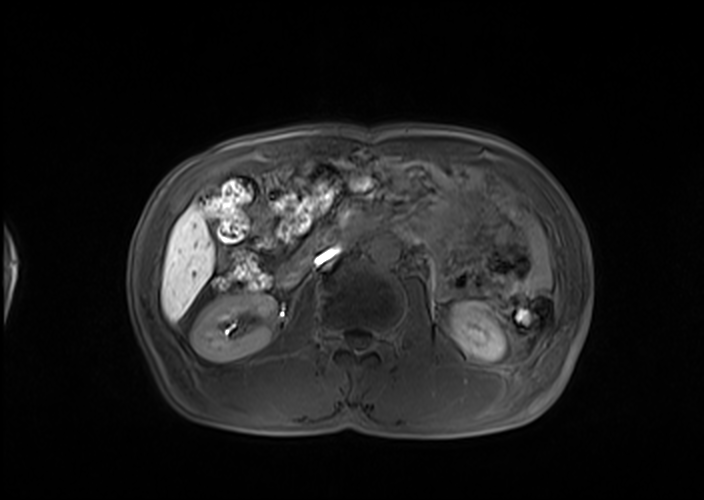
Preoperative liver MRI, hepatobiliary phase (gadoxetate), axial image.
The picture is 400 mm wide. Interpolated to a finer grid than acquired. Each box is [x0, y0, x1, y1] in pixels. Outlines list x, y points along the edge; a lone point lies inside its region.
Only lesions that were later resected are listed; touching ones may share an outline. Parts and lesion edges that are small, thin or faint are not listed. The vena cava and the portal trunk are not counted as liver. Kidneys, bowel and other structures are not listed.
The liver occupies [162, 202, 217, 323]. The right paraspinal musculature lies at (285, 391). Left paraspinal musculature: [362, 362, 505, 425].
This slice passes through no resected lesion.